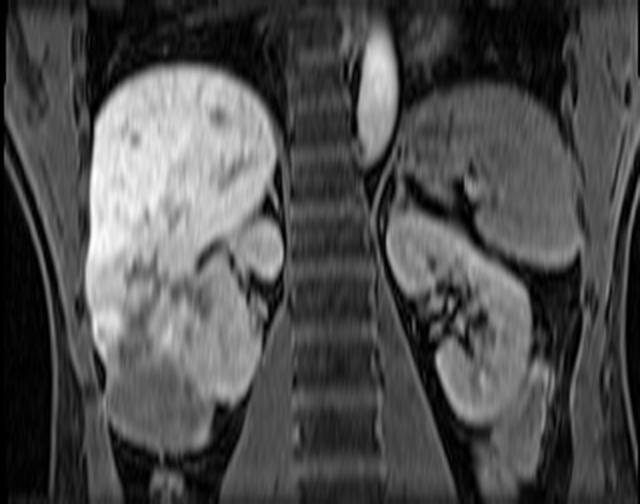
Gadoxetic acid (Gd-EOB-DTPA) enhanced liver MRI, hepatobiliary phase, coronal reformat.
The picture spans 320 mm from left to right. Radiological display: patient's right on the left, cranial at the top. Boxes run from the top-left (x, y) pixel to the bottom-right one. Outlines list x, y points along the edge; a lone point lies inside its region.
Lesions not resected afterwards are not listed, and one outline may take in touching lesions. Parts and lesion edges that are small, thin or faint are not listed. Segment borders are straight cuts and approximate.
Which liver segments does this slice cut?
Segments 6 and 7.
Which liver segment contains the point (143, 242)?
Segment 6.
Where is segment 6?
Outline 90,189 261,189 247,215 209,237 191,267 195,280 213,281 207,292 215,302 205,309 206,328 181,323 187,369 211,407 202,447 133,447 106,411 108,365 86,292.
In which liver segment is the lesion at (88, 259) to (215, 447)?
Segment 6.
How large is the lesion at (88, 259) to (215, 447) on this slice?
About 100 mm.
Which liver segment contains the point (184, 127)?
Segment 7.